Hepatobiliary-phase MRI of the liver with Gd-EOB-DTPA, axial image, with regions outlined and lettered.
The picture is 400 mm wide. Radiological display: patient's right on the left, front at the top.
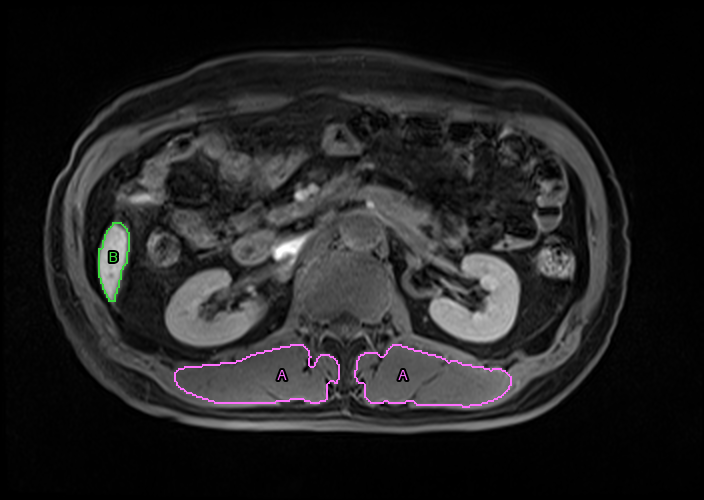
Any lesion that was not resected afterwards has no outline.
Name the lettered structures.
A: paraspinal musculature
B: liver